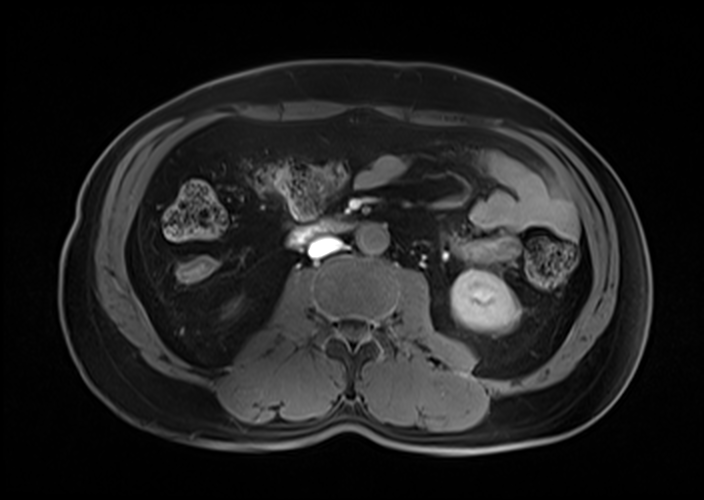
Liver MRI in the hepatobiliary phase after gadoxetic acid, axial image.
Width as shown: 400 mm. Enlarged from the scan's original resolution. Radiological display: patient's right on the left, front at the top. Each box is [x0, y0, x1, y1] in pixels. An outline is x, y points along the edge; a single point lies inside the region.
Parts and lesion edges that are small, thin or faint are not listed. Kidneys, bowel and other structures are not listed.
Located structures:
- Right paraspinal muscle group: outline 278,338 285,338 291,344 290,354 307,352 335,360 339,364 339,387 327,407 315,415 288,417 276,401 273,415 265,423 240,419 218,399 218,382 248,364 267,360 268,352
- Left paraspinal muscle group: outline 412,348 423,354 436,370 467,374 475,382 475,387 483,394 483,405 473,425 422,427 419,421 396,423 378,419 370,411 360,393 362,366 378,356 391,360 401,354 409,358